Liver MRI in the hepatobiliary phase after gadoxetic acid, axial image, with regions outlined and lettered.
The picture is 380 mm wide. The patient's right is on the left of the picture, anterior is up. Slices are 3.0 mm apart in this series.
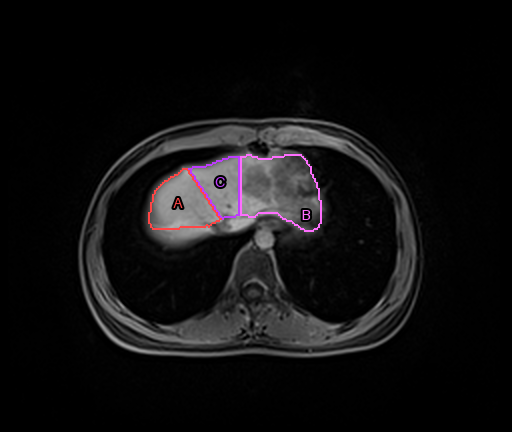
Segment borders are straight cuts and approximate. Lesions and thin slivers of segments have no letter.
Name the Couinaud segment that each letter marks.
A: segment VIII
B: segment II
C: segment IV